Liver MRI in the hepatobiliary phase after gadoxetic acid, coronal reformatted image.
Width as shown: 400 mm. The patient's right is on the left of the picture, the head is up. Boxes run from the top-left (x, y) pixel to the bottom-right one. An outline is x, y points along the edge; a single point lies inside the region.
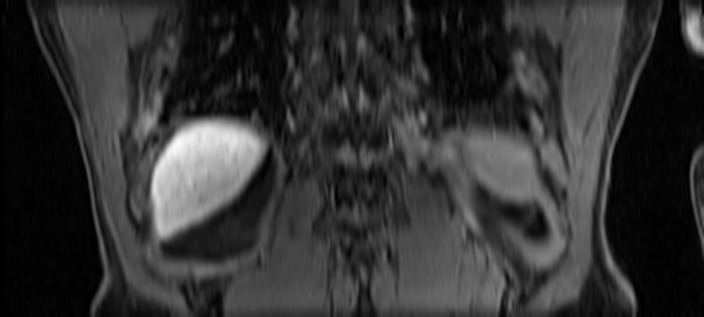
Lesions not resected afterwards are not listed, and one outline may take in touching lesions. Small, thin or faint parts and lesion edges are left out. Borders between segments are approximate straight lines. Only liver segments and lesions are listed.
Segment VI lies at outline 173,142 258,142 261,151 249,178 237,194 211,210 208,216 202,216 200,221 193,221 190,226 181,226 179,231 161,237 154,220 152,181 156,165. Segment VII: outline 196,122 229,122 229,125 231,127 244,127 247,132 250,132 253,137 257,138 257,141 256,142 175,142 174,141 174,138 178,135 179,132 182,132 185,127 194,127 196,125.
This slice passes through no resected lesion.